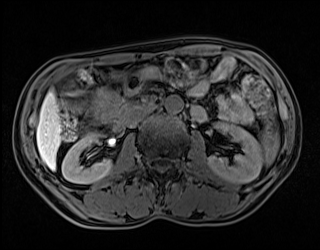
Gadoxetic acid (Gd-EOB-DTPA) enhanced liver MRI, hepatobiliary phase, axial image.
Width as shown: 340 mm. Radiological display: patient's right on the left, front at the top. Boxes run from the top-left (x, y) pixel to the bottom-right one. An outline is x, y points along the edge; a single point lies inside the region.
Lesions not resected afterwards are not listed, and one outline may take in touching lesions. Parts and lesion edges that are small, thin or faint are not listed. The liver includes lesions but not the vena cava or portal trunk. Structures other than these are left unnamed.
Liver: (37, 85) to (60, 171). The spleen lies at (264, 135) to (277, 162). The right paraspinal musculature is seen at (83, 181) to (154, 217). The left paraspinal musculature is seen at (165, 181) to (238, 216).